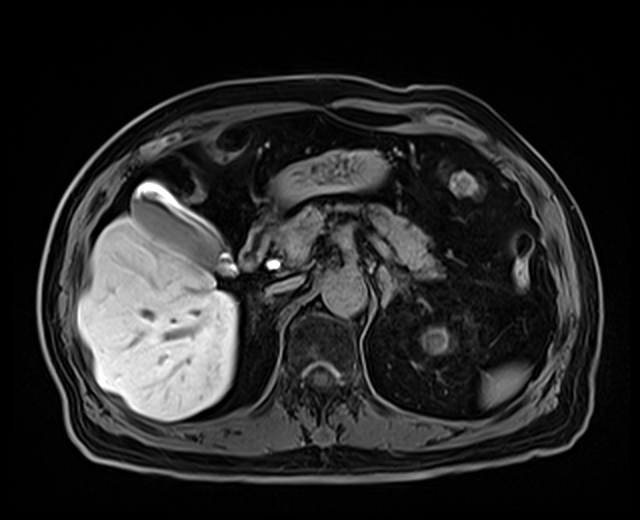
Liver MRI in the hepatobiliary phase after gadoxetic acid, axial image.
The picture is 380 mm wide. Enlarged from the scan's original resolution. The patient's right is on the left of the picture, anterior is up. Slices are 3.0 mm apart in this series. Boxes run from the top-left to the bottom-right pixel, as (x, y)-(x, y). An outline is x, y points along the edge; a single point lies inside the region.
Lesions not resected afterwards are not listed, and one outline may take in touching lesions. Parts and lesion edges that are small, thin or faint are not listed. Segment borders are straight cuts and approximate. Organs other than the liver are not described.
{"segment V": "(78, 214)-(237, 317)", "segment VI": "(78, 316)-(237, 421)"}
No lesion that was later resected is cut by this slice.